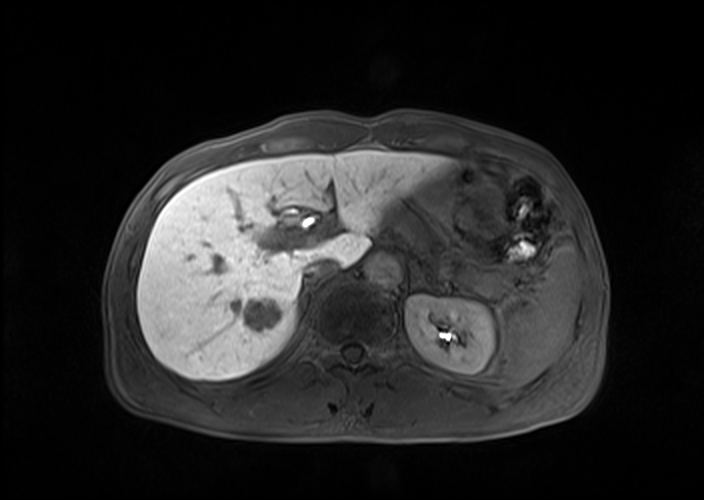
Liver MRI in the hepatobiliary phase after gadoxetic acid, axial slice.
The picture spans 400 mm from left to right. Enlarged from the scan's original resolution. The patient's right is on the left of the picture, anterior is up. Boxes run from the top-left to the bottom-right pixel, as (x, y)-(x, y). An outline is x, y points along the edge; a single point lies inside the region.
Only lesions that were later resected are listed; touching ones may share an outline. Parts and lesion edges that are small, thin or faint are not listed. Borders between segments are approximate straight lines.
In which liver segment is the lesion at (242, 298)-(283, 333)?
Segment VII.
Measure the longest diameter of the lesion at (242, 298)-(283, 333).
About 25 mm.
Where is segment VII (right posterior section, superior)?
Outline (146, 242) (274, 280) (297, 282) (297, 315) (279, 355) (255, 371) (223, 381) (184, 379) (162, 365) (142, 335) (136, 311) (136, 288).
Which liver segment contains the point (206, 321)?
Segment VII (right posterior section, superior).
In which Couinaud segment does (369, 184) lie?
Segment III (left lateral section, inferior).
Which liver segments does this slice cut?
Segments I, III, IV, VII and VIII.
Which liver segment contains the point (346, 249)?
Segment I (caudate lobe).
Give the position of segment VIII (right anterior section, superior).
Outline (214, 168) (273, 222) (279, 243) (307, 262) (299, 281) (274, 279) (201, 255) (148, 243) (150, 230) (164, 204) (186, 182).
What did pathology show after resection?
Hepatocellular carcinoma.